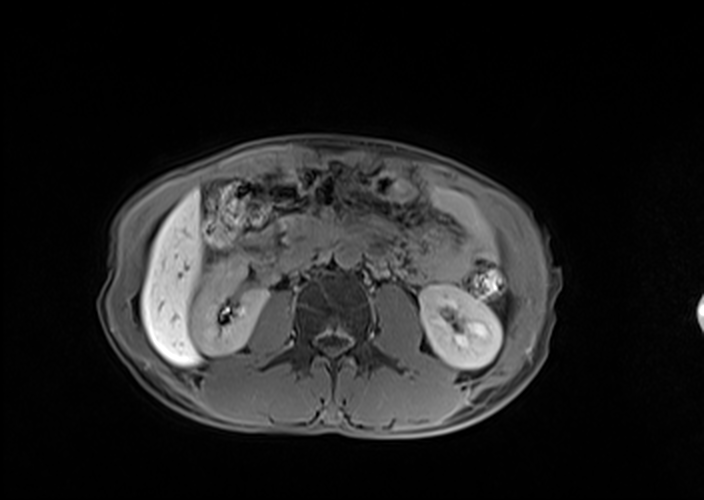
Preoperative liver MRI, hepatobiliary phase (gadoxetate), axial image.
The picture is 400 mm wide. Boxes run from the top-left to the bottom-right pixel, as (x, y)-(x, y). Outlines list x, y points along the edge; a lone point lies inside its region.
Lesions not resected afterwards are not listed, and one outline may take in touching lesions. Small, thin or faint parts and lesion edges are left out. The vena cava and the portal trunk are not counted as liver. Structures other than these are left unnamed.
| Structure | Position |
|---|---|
| liver | (142, 192)-(199, 363) |
| right paraspinal musculature | (206, 362)-(331, 423) |
| left paraspinal musculature | (340, 362)-(461, 429) |
No lesion that was later resected is cut by this slice.